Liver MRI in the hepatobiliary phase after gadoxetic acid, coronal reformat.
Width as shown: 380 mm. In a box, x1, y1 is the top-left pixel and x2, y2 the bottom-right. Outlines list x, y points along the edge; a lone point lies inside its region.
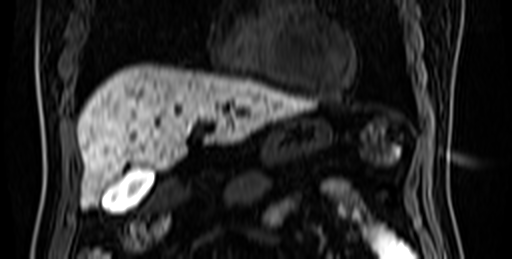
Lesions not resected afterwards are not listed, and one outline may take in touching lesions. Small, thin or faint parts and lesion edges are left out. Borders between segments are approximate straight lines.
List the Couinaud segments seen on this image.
Couinaud segments II, III, IV, V and VIII.
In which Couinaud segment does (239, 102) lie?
Couinaud segment II.
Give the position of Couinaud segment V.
Outline 82,150 119,150 121,168 117,176 103,187 95,205 82,205.
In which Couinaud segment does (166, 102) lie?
Couinaud segment IV.
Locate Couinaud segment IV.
Outline 128,65 175,65 177,69 217,77 211,120 197,120 191,126 185,138 187,152 166,169 155,169 138,161 127,161 122,165 120,150 128,132 124,110 134,91 126,75.